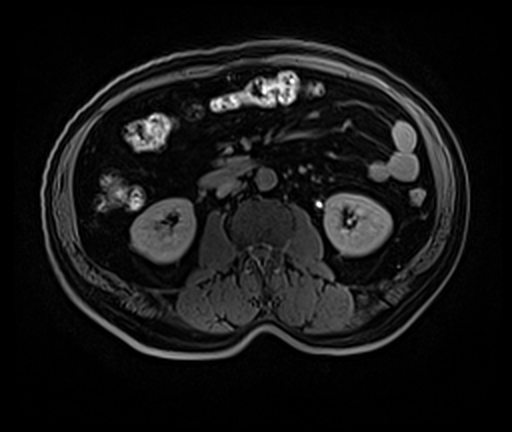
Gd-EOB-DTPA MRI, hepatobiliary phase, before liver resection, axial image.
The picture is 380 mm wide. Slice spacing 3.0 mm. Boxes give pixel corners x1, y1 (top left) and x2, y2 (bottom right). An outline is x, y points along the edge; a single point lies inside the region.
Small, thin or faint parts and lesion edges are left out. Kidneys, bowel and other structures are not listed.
The right paraspinal muscle group (erector spinae) occupies outline 232,274 236,288 242,274 259,280 259,297 253,300 259,311 245,325 234,325 218,313 215,319 218,324 229,326 227,333 204,331 184,323 178,311 178,296 208,284 225,282. The left paraspinal muscle group (erector spinae) lies at outline 292,272 298,282 302,278 317,280 322,292 328,286 347,288 353,294 351,317 331,329 314,329 314,322 305,317 299,325 286,323 278,296 272,291 272,274 289,280.